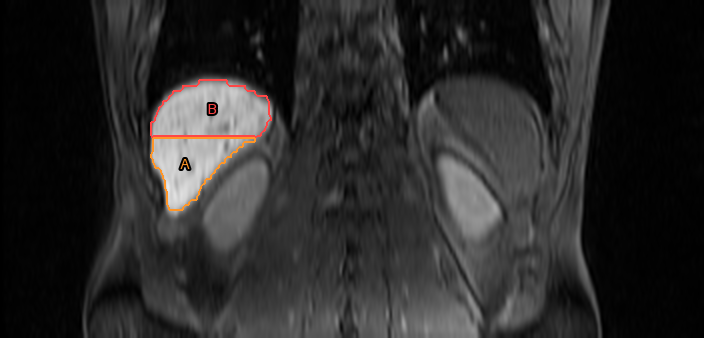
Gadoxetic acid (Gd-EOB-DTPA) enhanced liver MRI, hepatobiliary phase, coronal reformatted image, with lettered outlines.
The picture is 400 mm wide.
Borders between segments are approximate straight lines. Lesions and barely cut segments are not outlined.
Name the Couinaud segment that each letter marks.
A: segment VI (right posterior section, inferior)
B: segment VII (right posterior section, superior)